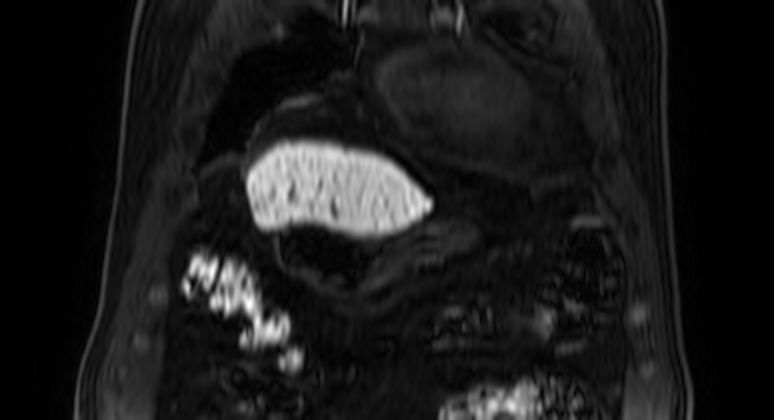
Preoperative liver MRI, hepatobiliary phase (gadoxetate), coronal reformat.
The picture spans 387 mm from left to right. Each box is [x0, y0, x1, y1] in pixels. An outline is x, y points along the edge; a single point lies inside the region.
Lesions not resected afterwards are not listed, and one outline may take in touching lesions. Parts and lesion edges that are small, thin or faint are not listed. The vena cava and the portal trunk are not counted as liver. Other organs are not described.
The liver is seen at [248, 137, 427, 235].
This slice passes through no resected lesion.